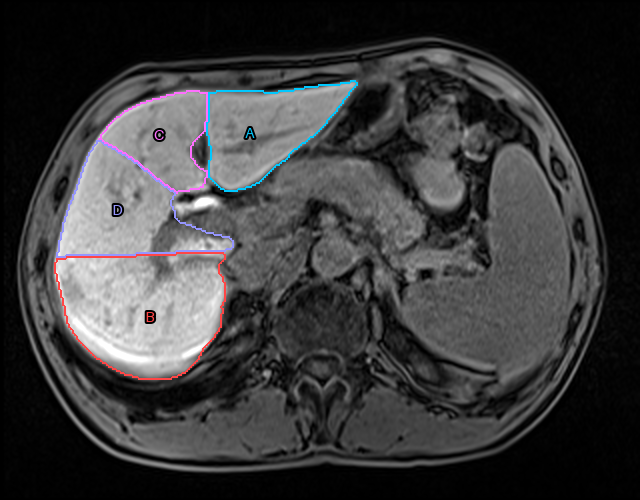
Liver MRI in the hepatobiliary phase after gadoxetic acid, axial image, with regions outlined and lettered.
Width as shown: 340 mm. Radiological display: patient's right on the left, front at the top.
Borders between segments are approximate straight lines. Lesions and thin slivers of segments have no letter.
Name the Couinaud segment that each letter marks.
A: segment III
B: segment VI
C: segment IV
D: segment V